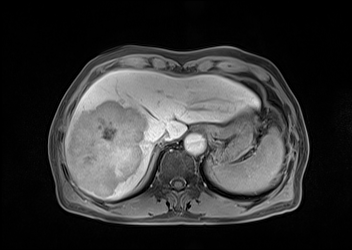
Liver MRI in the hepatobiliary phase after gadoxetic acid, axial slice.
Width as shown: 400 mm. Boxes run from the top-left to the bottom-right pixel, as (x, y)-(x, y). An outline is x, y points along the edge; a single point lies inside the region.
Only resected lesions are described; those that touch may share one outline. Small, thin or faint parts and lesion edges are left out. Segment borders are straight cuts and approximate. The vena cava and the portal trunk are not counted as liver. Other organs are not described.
The liver lies at (66, 70)-(260, 198). Spleen: outline (272, 129) (278, 132) (282, 142) (282, 157) (280, 158) (278, 171) (274, 176) (266, 184) (254, 190) (235, 190) (221, 184) (213, 173) (213, 166) (236, 165) (248, 160) (255, 155) (264, 137) (267, 136). The liver lesion occupies (66, 100)-(147, 197), located in segments VII and VIII, measuring 112 mm on this slice.